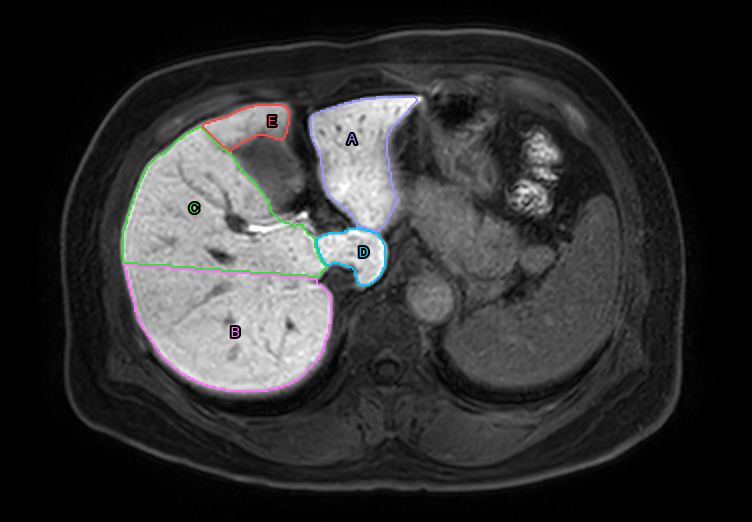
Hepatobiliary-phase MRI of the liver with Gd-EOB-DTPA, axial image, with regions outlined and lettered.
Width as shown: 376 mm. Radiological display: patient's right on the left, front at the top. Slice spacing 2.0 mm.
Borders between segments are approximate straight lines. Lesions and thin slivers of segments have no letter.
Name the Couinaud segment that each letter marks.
A: Couinaud segment III
B: Couinaud segment VII
C: Couinaud segment VIII
D: Couinaud segment I
E: Couinaud segment IV